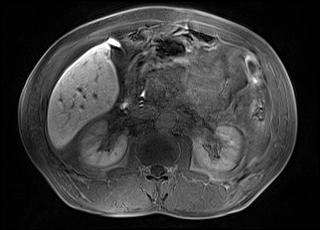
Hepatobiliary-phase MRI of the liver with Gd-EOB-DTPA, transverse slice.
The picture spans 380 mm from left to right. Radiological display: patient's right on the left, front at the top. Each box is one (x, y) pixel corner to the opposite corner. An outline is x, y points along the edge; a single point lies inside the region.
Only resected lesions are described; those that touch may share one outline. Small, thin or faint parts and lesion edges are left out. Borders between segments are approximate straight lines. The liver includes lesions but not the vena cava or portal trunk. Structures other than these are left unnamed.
Liver: (48, 44) to (117, 147). The right paraspinal muscle group occupies (88, 178) to (155, 208). The left paraspinal muscle group lies at (162, 179) to (225, 211).
This slice passes through no resected lesion.